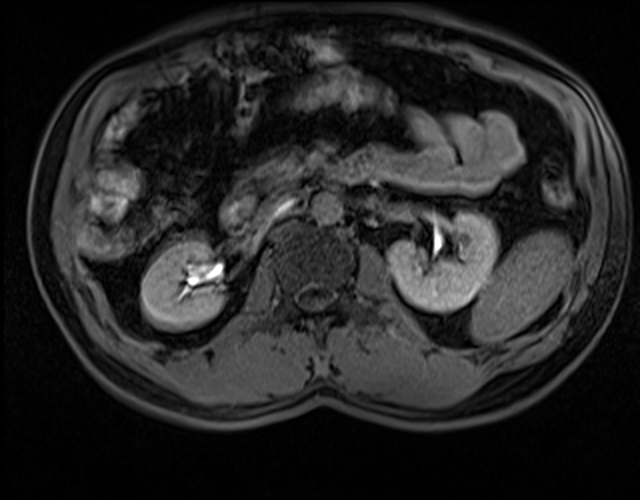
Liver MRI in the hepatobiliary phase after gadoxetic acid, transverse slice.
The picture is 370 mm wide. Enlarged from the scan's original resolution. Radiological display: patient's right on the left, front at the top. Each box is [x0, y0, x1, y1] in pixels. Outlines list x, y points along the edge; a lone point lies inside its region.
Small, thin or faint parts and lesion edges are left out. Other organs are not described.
Findings:
- Spleen: outline 544,232 559,236 567,248 567,267 561,281 545,298 543,305 509,335 495,339 476,337 474,330 470,329 470,320 474,319 478,296 492,283 504,260 509,260 520,246 537,240
- Right paraspinal muscle group (erector spinae): outline 282,328 315,346 305,366 309,377 299,391 270,391 267,399 251,403 210,401 182,391 164,375 168,360 199,352 209,362 214,348 239,346 262,330 279,338
- Left paraspinal muscle group (erector spinae): outline 368,326 384,336 393,326 426,358 459,354 483,372 483,381 463,395 439,401 352,393 328,361 328,340 334,328 361,332